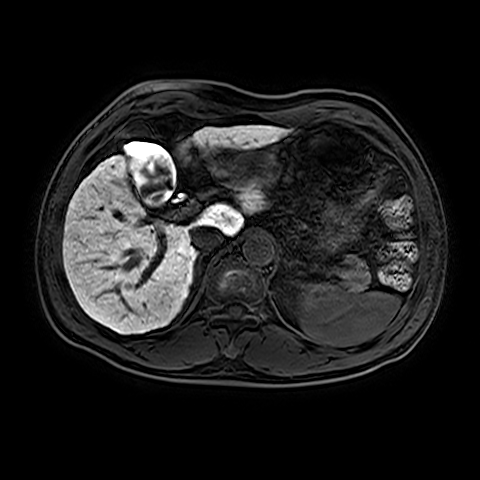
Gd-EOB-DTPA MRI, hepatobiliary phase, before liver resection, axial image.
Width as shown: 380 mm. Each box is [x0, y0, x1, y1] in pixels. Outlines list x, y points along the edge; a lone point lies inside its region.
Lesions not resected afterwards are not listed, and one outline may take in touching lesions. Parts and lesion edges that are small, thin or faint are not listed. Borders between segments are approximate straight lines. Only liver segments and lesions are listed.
Segment I (caudate lobe): outline 216,204 228,205 240,212 242,215 242,225 234,234 229,235 214,226 201,225 197,223 202,214 209,207. Segment III (left lateral section, inferior) occupies outline 239,125 265,125 287,131 274,141 253,147 200,145 193,139 195,133 205,127 and outline 247,185 253,185 258,190 262,201 261,207 251,212 245,211 243,209 239,198 240,189. Segment V (right anterior section, inferior) lies at outline 114,156 120,156 124,160 126,185 144,212 142,223 153,228 157,243 63,259 65,222 71,199 83,180 102,162 and outline 170,225 172,225 175,227 183,227 185,228 187,230 187,235 188,236 188,238 179,239 178,240 173,240 172,241 168,241 167,239 167,235 165,231 165,227. Segment VI (right posterior section, inferior): outline 185,239 188,239 192,257 191,278 187,293 178,311 166,324 143,332 120,333 91,317 78,302 64,267 64,259 155,244 153,262 156,266 164,257 168,242.
This slice passes through no resected lesion.